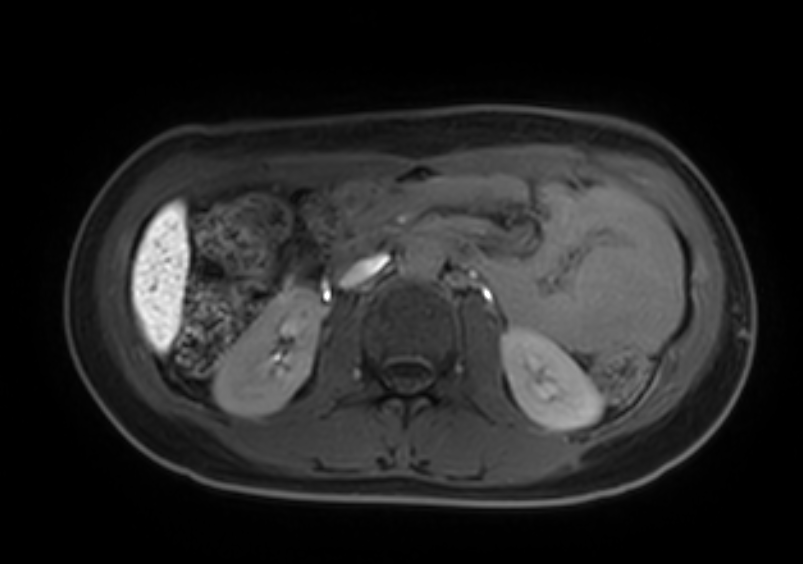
Gadoxetic acid (Gd-EOB-DTPA) enhanced liver MRI, hepatobiliary phase, axial image.
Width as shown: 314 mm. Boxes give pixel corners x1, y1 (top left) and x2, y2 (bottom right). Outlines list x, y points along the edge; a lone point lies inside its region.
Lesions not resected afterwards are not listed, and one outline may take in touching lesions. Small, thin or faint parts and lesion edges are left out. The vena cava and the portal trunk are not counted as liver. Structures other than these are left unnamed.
The liver lies at outline 172,206 182,212 187,264 177,328 169,343 158,347 136,308 134,274 150,226. The spleen is seen at outline 595,190 619,191 656,212 677,244 682,275 664,278 642,251 618,236 591,205 589,196. Right paraspinal muscle group: outline 341,402 384,409 398,416 403,454 397,462 387,463 378,457 378,471 331,470 314,458 311,468 295,468 262,458 237,437 239,422 281,428 302,421 325,421. The left paraspinal muscle group occupies outline 427,409 475,412 523,434 556,438 563,446 561,457 549,470 525,479 485,479 481,473 434,475 428,459 414,460 413,421.